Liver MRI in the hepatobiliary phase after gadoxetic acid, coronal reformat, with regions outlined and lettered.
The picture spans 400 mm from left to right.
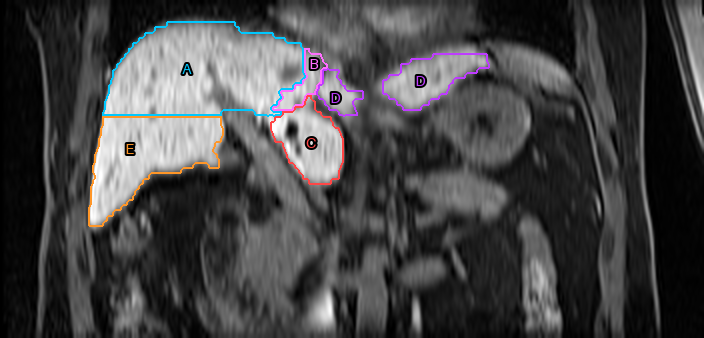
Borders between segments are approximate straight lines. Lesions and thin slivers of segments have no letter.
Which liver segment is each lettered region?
A: segment 8
B: segment 4
C: segment 1
D: segment 2
E: segment 5